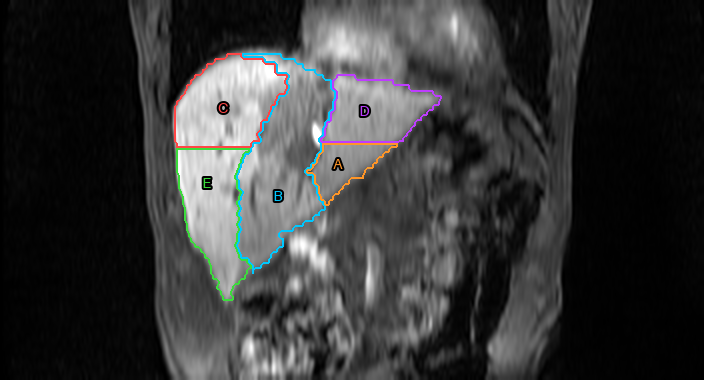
Liver MRI in the hepatobiliary phase after gadoxetic acid, coronal reformatted image, with lettered outlines.
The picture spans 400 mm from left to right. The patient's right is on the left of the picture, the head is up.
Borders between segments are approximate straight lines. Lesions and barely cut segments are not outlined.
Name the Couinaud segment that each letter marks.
A: segment III
B: segment IV
C: segment VIII
D: segment II
E: segment V